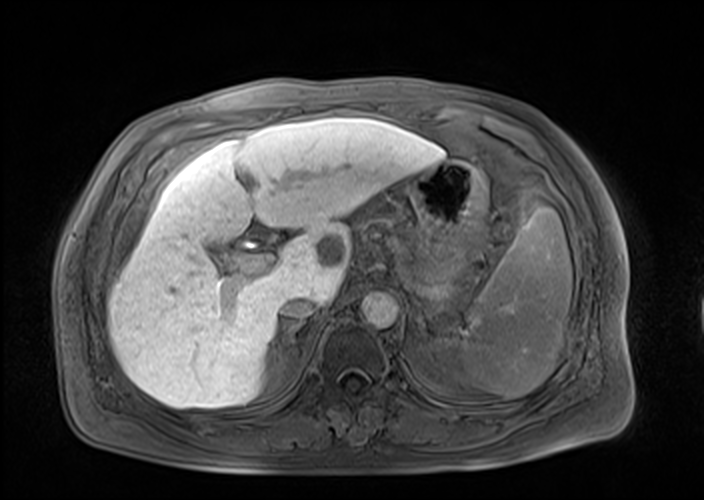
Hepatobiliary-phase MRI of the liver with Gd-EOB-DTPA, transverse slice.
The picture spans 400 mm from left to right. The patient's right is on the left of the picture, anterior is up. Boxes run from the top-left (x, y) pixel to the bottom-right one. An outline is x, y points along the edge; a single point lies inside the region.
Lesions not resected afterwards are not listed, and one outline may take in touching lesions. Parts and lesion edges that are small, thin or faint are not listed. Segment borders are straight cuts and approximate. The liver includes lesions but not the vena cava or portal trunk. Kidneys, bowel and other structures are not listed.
The liver lies at outline 324,118 367,118 397,126 433,142 447,159 398,179 335,220 349,228 345,277 331,303 288,297 277,310 277,333 267,342 261,387 251,401 239,407 172,407 154,399 124,373 110,345 108,300 164,190 182,168 220,144 237,140 241,146 264,128. The spleen is seen at (452, 208) to (569, 393). The hepatic lesion lies at (314, 232) to (347, 269), in segment 1, measuring 22 mm on this slice, hypointense relative to the liver.